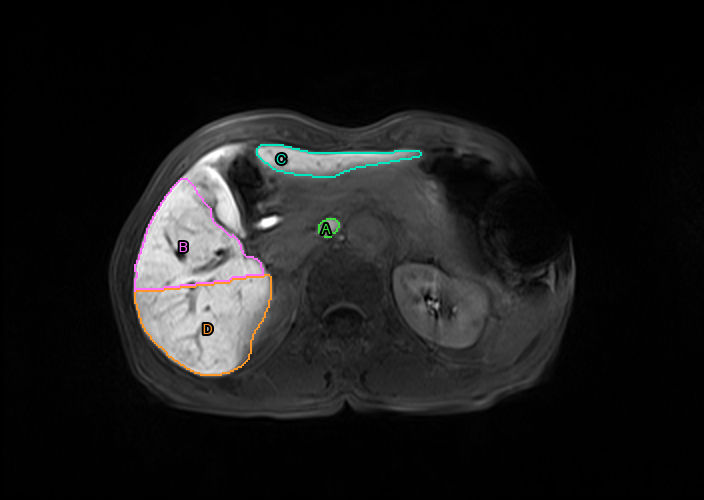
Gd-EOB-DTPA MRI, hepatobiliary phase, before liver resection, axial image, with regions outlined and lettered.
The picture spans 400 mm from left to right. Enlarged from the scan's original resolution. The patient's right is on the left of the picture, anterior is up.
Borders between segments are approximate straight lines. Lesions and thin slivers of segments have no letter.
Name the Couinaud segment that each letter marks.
A: segment I (caudate lobe)
B: segment V (right anterior section, inferior)
C: segment III (left lateral section, inferior)
D: segment VI (right posterior section, inferior)